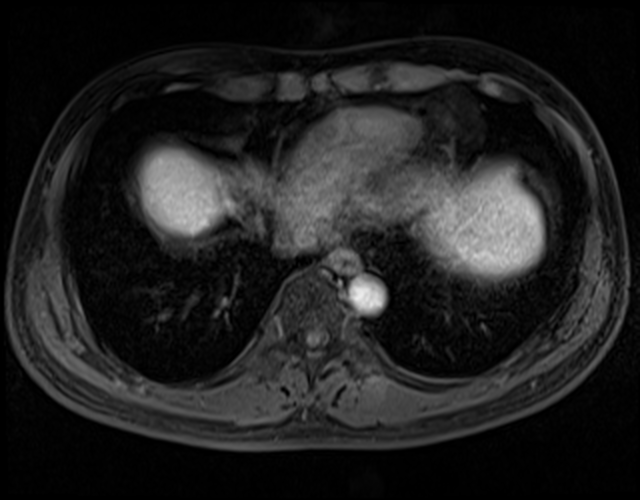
Liver MRI in the hepatobiliary phase after gadoxetic acid, transverse slice.
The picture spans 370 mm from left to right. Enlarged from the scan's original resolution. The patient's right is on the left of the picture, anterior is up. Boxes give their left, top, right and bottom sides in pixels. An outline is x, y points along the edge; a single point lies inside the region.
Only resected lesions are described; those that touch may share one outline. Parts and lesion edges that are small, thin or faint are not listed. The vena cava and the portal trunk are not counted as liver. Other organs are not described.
The liver lies at outline (160, 150) (185, 152) (233, 182) (229, 192) (231, 205) (195, 233) (164, 227) (144, 203) (142, 168) (144, 162) and outline (492, 166) (509, 168) (515, 176) (515, 183) (539, 204) (543, 251) (521, 275) (468, 275) (436, 257) (428, 245) (426, 230) (432, 212) (450, 192).
This slice passes through no resected lesion.